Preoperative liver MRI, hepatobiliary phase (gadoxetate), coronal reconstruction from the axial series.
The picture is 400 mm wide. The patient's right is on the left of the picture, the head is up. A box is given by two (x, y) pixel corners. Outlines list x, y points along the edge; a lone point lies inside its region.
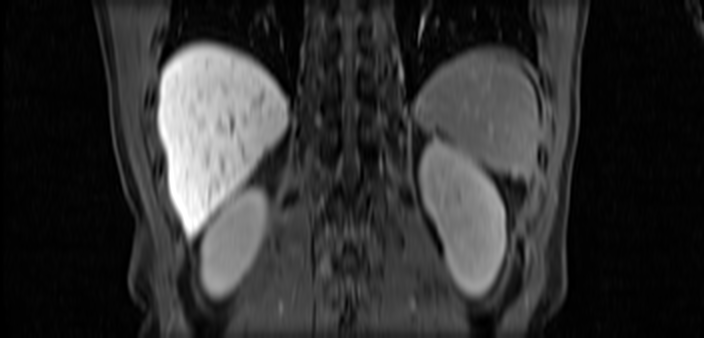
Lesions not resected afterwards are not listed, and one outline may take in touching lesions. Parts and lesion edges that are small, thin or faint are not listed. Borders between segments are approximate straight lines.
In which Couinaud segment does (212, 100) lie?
Segment VII.
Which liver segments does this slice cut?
Segments VI and VII.